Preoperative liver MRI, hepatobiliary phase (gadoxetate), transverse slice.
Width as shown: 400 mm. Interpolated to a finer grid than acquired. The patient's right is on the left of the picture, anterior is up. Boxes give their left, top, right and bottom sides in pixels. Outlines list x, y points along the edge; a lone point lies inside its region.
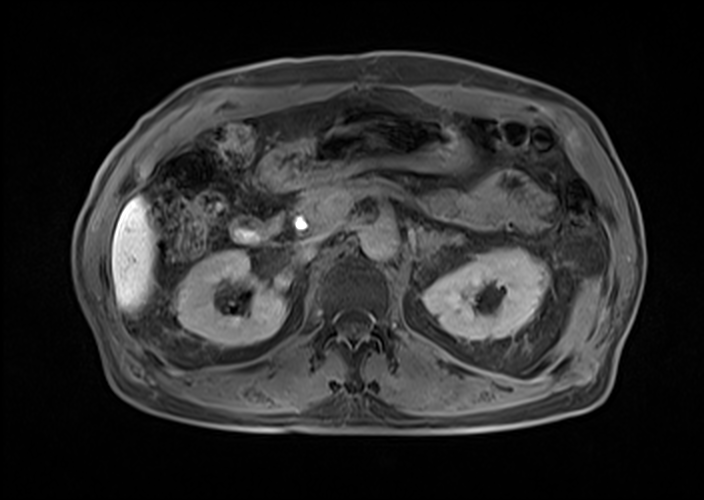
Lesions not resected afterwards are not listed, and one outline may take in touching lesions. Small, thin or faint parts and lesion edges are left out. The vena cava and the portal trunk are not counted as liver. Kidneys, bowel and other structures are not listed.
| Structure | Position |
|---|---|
| liver | left=112, top=196, right=155, bottom=313 |
| spleen | outline (590, 282) (595, 282) (597, 284) (595, 297) (593, 298) (593, 311) (591, 312) (591, 319) (581, 328) (579, 333) (568, 337) (568, 326) (572, 323) (572, 306) (576, 305) (576, 298) (578, 297) (578, 294) (583, 292) (584, 288) |
| right paraspinal muscle group (erector spinae) | left=196, top=352, right=347, bottom=411 |
| left paraspinal muscle group (erector spinae) | left=360, top=350, right=493, bottom=413 |
No resected lesion lies on this slice.